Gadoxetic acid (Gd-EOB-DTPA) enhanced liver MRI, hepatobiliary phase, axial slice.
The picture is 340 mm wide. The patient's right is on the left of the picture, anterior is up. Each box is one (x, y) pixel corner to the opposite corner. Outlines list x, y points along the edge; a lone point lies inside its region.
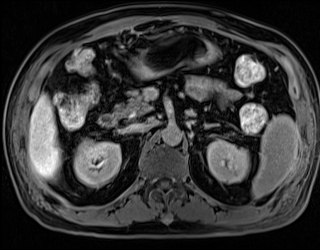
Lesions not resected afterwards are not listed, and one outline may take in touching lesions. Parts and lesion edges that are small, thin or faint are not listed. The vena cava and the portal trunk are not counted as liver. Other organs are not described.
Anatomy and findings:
- Liver: (29, 95) to (61, 180)
- Spleen: (254, 117) to (295, 195)
- Right paraspinal musculature: outline 133,196 138,196 147,207 149,206 149,198 151,197 156,203 161,204 160,212 144,220 115,223 101,223 83,220 78,217 79,214 83,214 84,212 113,213 114,211 123,207
- Left paraspinal musculature: outline 192,196 202,200 215,213 253,209 256,214 246,219 233,221 205,221 200,218 192,220 179,217 170,207 171,201 179,200 183,206 190,201
No lesion that was later resected is cut by this slice.